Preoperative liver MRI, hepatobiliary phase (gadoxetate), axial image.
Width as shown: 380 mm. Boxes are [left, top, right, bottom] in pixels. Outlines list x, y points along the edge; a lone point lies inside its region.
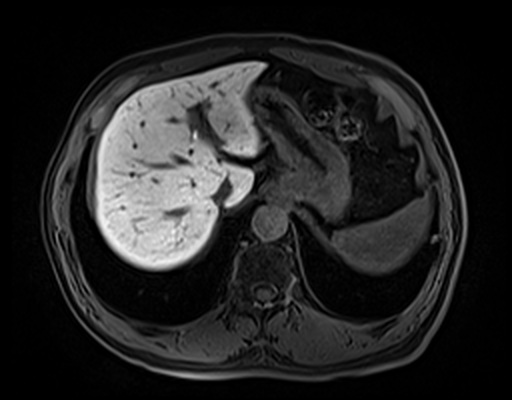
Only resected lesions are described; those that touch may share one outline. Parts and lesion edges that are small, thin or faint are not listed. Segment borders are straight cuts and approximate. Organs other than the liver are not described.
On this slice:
- Segment I: [216, 162, 253, 207]
- Segment III: outline 238,62 267,64 267,67 247,84 243,94 243,101 259,134 259,151 255,155 238,155 224,149 224,142 212,127 204,104 194,99 184,81 188,76 203,74 208,70
- Segment IV: outline 180,78 183,78 189,93 197,102 187,112 189,129 195,132 198,138 213,146 217,158 215,173 182,159 137,127 114,117 116,110 138,90
- Segment VII: outline 204,200 211,200 217,208 211,231 205,243 191,257 171,267 154,269 132,263 108,243 98,223 98,218 102,216 146,210 169,210
- Segment VIII: outline 112,118 137,128 182,160 215,174 221,183 211,199 169,209 146,209 98,217 98,148 104,130
No lesion that was later resected is cut by this slice.